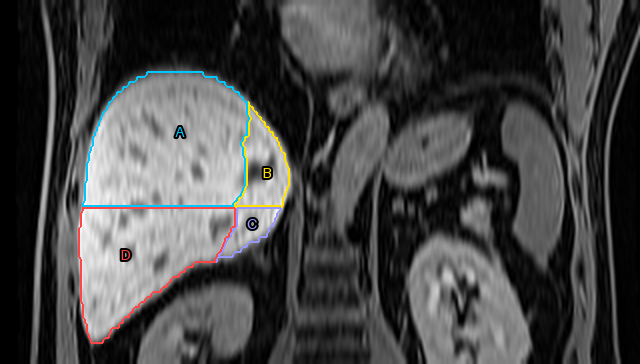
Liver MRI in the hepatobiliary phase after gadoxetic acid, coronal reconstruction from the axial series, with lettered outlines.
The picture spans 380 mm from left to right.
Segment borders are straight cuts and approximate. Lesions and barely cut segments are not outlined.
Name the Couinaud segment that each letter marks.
A: S8
B: S7
C: S6
D: S5